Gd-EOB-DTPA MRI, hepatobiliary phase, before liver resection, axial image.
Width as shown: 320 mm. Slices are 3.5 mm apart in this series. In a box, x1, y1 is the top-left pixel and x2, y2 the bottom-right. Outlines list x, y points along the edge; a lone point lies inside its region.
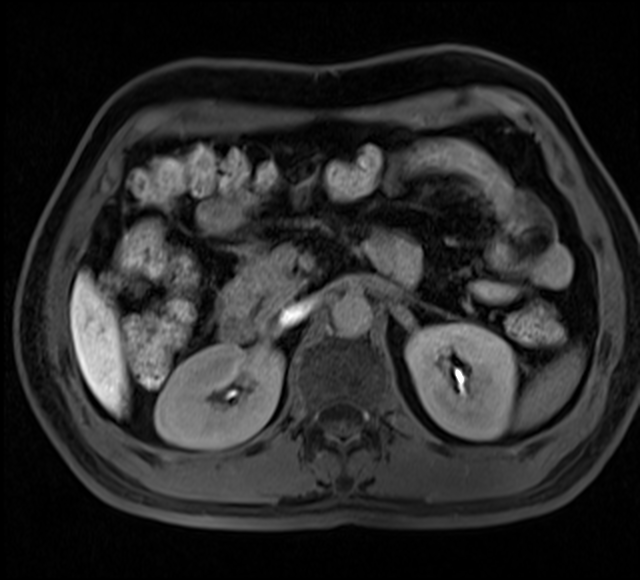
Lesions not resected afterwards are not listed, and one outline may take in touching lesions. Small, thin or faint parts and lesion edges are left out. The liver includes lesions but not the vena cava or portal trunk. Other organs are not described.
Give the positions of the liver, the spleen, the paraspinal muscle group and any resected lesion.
The liver occupies x1=70 y1=276 x2=121 y2=411. Spleen: outline 572,348 581,350 583,365 571,391 547,417 527,427 518,425 516,418 530,382 540,372 563,360. The right paraspinal muscle group occupies x1=154 y1=438 x2=337 y2=503. The left paraspinal muscle group occupies x1=350 y1=440 x2=537 y2=501.
No lesion that was later resected is cut by this slice.